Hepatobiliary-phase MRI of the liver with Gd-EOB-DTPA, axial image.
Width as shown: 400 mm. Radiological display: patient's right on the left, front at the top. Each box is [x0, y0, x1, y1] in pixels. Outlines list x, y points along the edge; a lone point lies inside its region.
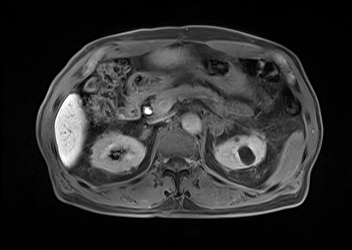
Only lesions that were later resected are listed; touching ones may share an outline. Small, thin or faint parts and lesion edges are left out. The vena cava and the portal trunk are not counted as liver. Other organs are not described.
The liver is seen at [54, 93, 87, 166]. Spleen: [280, 134, 301, 174]. The right paraspinal musculature is seen at [103, 177, 173, 206]. The left paraspinal musculature occupies [182, 177, 242, 206].
This slice passes through no resected lesion.